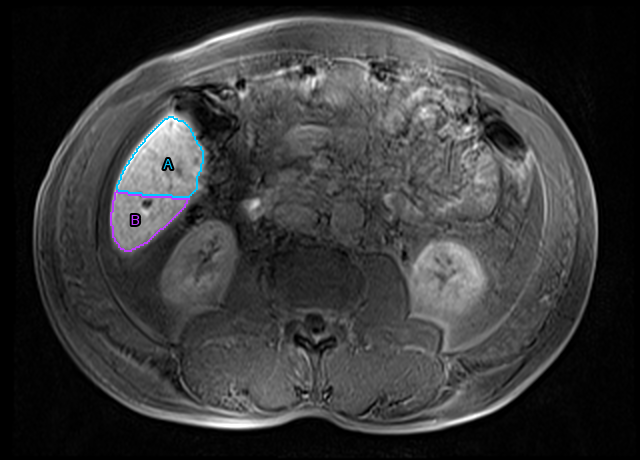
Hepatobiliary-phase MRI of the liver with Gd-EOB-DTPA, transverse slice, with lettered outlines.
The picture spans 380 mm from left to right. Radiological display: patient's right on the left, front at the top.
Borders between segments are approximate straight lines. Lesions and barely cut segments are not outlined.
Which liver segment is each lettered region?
A: segment V (right anterior section, inferior)
B: segment VI (right posterior section, inferior)